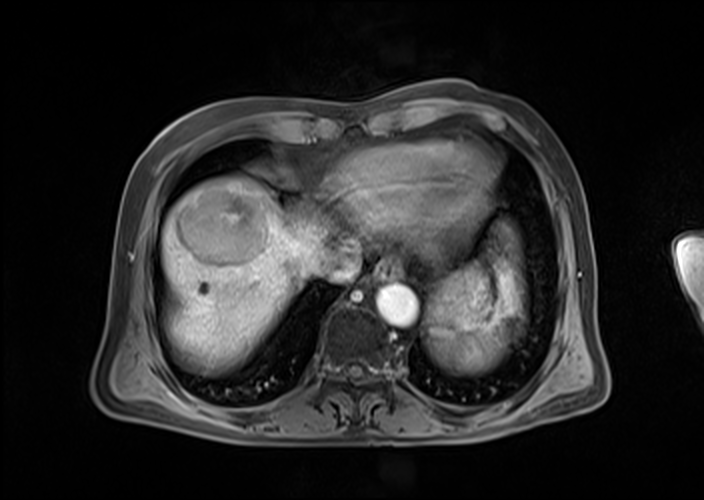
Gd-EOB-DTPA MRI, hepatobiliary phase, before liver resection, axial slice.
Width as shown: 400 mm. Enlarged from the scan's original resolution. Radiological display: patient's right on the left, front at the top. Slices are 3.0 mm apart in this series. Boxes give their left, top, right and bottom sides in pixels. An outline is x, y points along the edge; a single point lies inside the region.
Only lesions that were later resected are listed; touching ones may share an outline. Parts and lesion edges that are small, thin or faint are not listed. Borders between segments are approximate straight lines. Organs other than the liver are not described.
Segment IV (left medial section) lies at outline (230, 180) (251, 182) (273, 202) (290, 224) (309, 228) (315, 236) (313, 249) (302, 249) (200, 189) (214, 182). Segment VII (right posterior section, superior) lies at outline (282, 288) (287, 288) (287, 297) (279, 311) (253, 345) (229, 365) (198, 365) (172, 339) (170, 322) (176, 316). Segment VIII (right anterior section, superior) occupies outline (196, 188) (305, 250) (305, 261) (289, 276) (287, 287) (172, 317) (180, 305) (180, 296) (166, 271) (162, 228) (180, 198). The hepatic lesion lies at left=176, top=188, right=273, bottom=269, lying in segment VIII with extension into segment IV, 57 mm across on this slice, darker than the surrounding parenchyma.